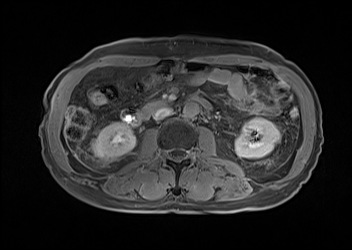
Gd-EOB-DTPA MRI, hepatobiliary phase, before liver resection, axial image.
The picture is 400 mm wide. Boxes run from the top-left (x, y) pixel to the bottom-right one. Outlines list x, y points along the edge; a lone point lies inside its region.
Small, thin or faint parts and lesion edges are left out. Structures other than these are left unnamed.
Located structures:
- Right paraspinal muscle group (erector spinae): (106, 172) to (173, 199)
- Left paraspinal muscle group (erector spinae): (183, 170) to (251, 201)